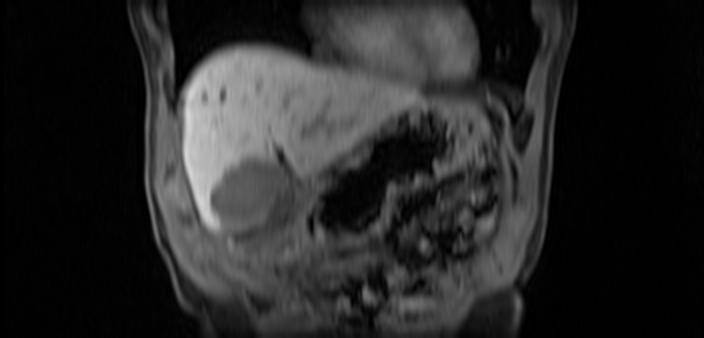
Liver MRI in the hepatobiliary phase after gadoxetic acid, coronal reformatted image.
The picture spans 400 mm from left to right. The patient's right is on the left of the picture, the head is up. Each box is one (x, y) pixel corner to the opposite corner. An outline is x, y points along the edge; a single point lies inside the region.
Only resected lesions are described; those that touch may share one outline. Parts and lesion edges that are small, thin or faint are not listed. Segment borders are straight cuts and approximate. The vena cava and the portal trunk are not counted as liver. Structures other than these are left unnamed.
The liver occupies outline 257,42 296,53 315,69 360,69 396,79 413,91 417,104 387,115 354,147 333,157 328,168 301,173 277,147 275,157 287,170 291,188 269,207 265,220 299,225 273,233 272,258 239,258 232,252 232,237 204,230 194,204 182,157 184,91 211,53 254,48. The hepatic lesion occupies outline 245,153 268,153 273,164 286,169 291,186 289,194 273,202 261,217 260,226 219,226 210,209 210,191 227,169 234,169 242,162, located in segment IV, 50 mm across on this slice, hypointense to the surrounding liver.